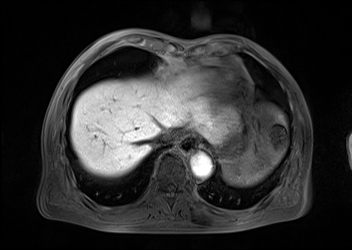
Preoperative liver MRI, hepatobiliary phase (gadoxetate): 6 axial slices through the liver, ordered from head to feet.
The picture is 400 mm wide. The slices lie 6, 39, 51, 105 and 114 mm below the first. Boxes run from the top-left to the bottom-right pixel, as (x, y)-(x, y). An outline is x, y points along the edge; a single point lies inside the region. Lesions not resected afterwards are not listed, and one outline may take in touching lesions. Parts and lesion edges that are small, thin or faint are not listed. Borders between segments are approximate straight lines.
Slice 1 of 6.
Seen here: Couinaud segments II, IV, VII and VIII.
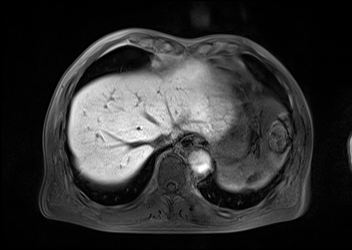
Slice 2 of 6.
Seen here: Couinaud segments II, IV, VII and VIII.
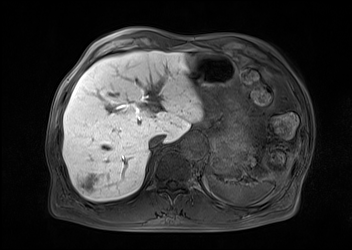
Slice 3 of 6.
Seen here: Couinaud segments I, II, IV, VII and VIII. Liver lesion at (77, 174)-(97, 194), located in Couinaud segment VII, 25 mm across on this slice, hypointense to the surrounding liver.
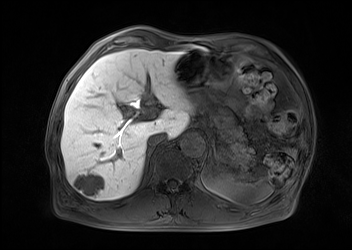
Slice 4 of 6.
Seen here: Couinaud segments I, III, IV, V and VI. Liver lesion at (73, 172)-(105, 196), located in Couinaud segment VI, measuring 38 mm on this slice, hypointense to the surrounding liver.
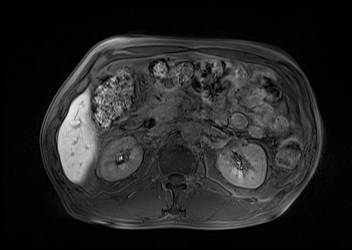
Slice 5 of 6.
Seen here: Couinaud segments V and VI.
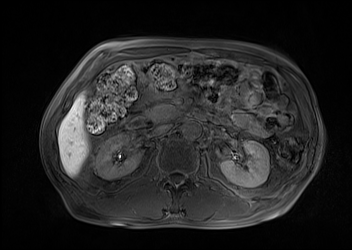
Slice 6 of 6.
Seen here: the liver.
Impression: liver lesion in Couinaud segment VI, up to 38 mm across; later resected. Pathology after resection: hepatic metastasis.